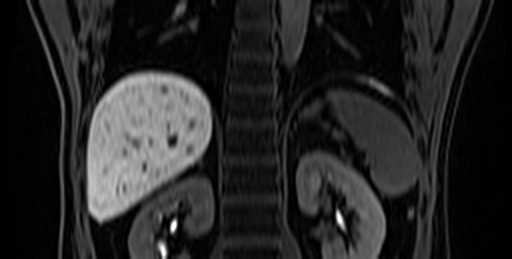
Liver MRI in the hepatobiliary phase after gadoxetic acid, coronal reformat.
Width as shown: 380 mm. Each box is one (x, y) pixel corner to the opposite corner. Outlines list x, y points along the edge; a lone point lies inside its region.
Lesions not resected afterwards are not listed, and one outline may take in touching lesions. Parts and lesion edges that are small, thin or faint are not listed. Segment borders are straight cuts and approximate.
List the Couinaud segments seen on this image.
Couinaud segments VI and VII.
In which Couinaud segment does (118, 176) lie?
Couinaud segment VI.
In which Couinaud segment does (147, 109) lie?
Couinaud segment VII.